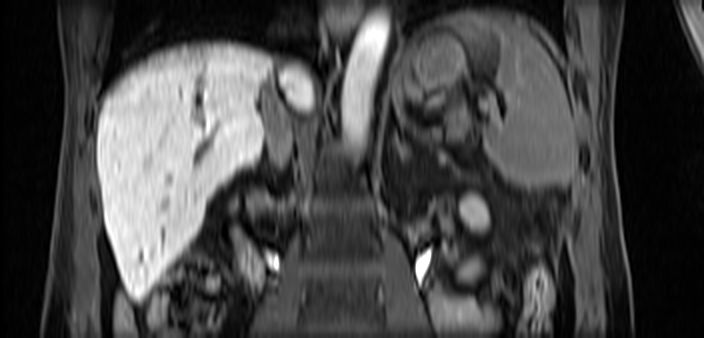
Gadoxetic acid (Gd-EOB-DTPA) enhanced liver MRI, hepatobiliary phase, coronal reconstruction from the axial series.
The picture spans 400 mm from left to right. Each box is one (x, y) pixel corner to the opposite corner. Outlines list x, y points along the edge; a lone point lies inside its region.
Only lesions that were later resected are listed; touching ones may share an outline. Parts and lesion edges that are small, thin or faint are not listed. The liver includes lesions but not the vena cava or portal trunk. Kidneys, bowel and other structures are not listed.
{"liver": "(98, 48) to (271, 305) and (278, 63) to (313, 110)", "spleen": "(484, 21) to (573, 184)"}